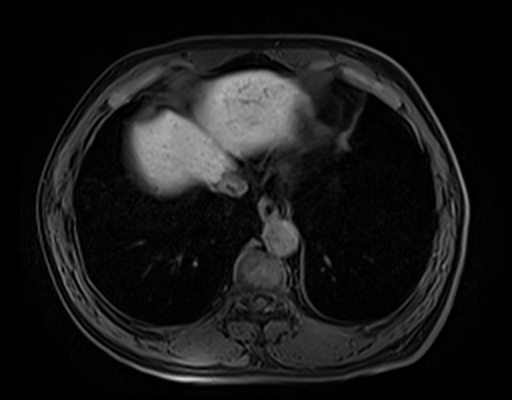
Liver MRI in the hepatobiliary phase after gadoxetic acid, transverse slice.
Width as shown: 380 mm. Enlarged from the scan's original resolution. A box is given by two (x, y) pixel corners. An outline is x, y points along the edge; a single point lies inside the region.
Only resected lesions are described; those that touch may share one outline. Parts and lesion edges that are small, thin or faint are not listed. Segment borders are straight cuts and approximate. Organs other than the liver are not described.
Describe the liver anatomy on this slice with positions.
Segment II (left lateral section, superior): outline (258, 70) (271, 72) (295, 84) (307, 98) (309, 109) (297, 116) (293, 141) (262, 147) (241, 155) (228, 153) (226, 157) (210, 84) (226, 76). Segment IV (left medial section) lies at outline (208, 86) (215, 102) (223, 149) (227, 158) (227, 165) (219, 175) (134, 127) (140, 122) (149, 122) (164, 112) (173, 112) (182, 118) (193, 120). Segment VIII (right anterior section, superior) occupies outline (134, 128) (187, 156) (215, 174) (217, 179) (190, 183) (175, 193) (152, 191) (136, 167) (132, 151).
No lesion that was later resected is cut by this slice.